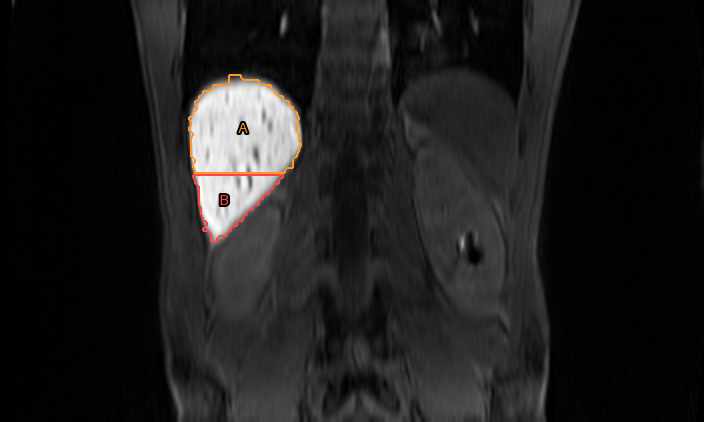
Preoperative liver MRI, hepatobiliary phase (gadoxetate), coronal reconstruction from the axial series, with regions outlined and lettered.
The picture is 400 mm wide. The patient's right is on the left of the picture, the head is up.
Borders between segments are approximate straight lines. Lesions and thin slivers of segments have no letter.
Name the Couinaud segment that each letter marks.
A: segment VII
B: segment VI